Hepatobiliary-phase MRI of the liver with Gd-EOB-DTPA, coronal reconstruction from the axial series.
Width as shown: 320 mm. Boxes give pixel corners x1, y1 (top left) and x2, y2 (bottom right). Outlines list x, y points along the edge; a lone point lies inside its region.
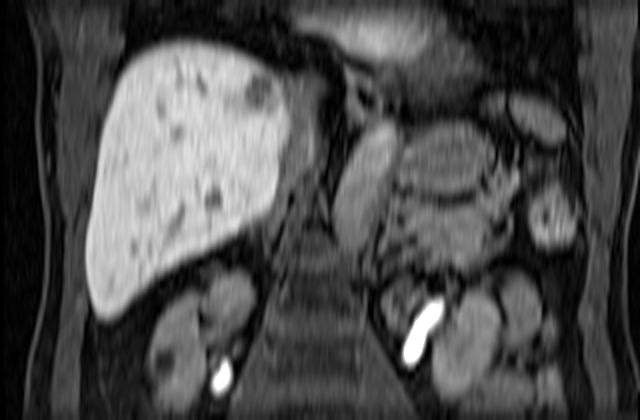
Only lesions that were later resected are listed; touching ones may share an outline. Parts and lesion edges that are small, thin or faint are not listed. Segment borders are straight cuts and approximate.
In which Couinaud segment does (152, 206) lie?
Segment 6.
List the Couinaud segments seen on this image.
Segments 6 and 7.
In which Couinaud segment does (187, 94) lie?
Segment 7.
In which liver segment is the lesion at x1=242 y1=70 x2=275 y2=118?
Segment 7.
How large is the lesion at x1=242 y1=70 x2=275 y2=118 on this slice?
About 26 mm.
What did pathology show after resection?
Hepatocellular carcinoma.